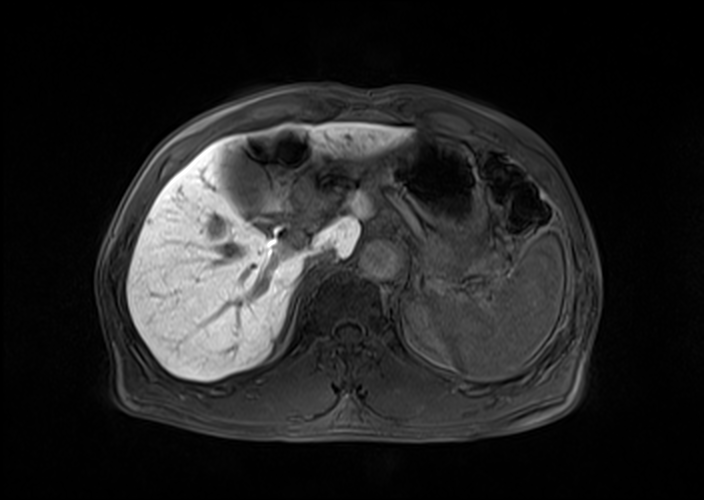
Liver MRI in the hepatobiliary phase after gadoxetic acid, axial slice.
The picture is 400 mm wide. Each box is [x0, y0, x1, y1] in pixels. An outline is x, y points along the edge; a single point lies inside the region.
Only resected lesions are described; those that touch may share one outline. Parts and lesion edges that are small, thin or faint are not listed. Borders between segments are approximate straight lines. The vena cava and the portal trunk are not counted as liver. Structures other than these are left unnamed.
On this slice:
- Liver: [126, 136, 301, 381] and [310, 122, 415, 155] and [312, 216, 359, 257]
- Spleen: outline 542,238 553,238 561,266 559,307 549,333 521,363 501,373 468,371 456,355 452,336 440,331 432,317 436,304 452,298 491,302
- Focal liver lesion: [208, 214, 225, 237]; in segment VIII; 14 mm across on this slice; darker than the surrounding parenchyma